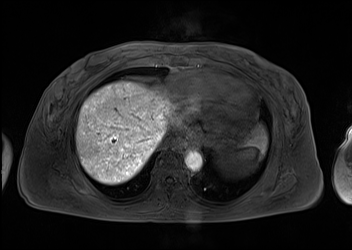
Liver MRI in the hepatobiliary phase after gadoxetic acid, axial slice.
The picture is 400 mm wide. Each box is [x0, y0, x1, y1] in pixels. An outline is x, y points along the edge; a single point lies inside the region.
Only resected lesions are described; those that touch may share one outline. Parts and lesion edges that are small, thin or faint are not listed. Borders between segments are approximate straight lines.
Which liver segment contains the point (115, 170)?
Segment 7.
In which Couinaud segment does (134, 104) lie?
Segment 4.
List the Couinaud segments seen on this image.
Segments 2, 4, 7 and 8.
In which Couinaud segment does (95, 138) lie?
Segment 8.